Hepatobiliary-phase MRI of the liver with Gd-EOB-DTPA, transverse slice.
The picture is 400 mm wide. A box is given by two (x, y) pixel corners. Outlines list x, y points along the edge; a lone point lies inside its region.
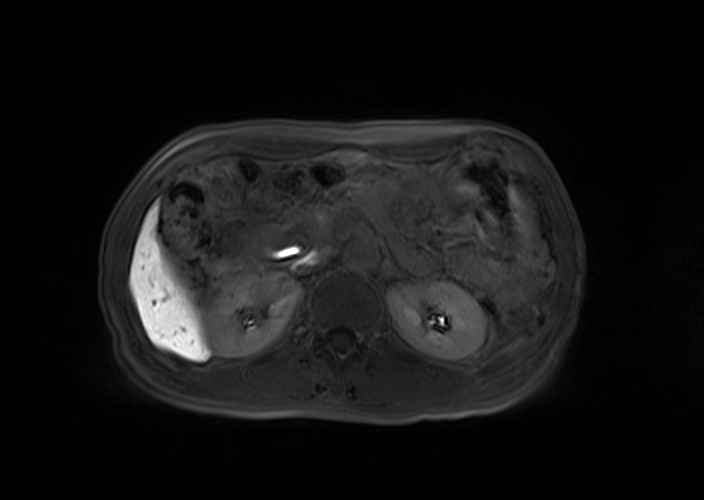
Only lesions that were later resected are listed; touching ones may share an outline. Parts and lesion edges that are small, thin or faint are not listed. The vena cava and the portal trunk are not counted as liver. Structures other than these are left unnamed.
Liver: outline (154, 200) (159, 200) (155, 235) (161, 246) (163, 265) (197, 316) (201, 339) (209, 350) (207, 361) (192, 361) (173, 349) (154, 345) (138, 311) (138, 300) (130, 285) (130, 270) (138, 234). The right paraspinal musculature lies at (286, 375). Left paraspinal musculature: (391, 381).
No lesion that was later resected is cut by this slice.